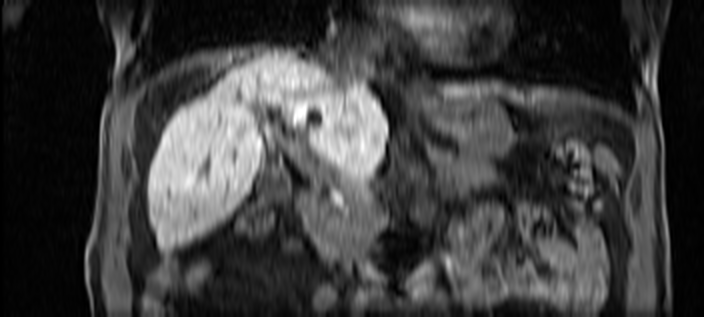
Preoperative liver MRI, hepatobiliary phase (gadoxetate), coronal reconstruction from the axial series.
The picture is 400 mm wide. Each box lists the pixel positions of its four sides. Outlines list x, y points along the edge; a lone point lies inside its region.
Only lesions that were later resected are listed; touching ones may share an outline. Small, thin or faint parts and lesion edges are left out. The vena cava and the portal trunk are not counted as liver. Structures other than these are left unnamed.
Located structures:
- Liver: outline (260, 48) (277, 48) (300, 63) (312, 63) (337, 90) (353, 79) (366, 79) (387, 117) (383, 157) (366, 184) (343, 184) (338, 165) (310, 146) (310, 133) (322, 120) (318, 105) (309, 105) (302, 115) (263, 115) (253, 128) (261, 151) (245, 194) (209, 231) (183, 242) (174, 253) (159, 253) (148, 181) (166, 128) (177, 111) (203, 100) and point (458, 92)